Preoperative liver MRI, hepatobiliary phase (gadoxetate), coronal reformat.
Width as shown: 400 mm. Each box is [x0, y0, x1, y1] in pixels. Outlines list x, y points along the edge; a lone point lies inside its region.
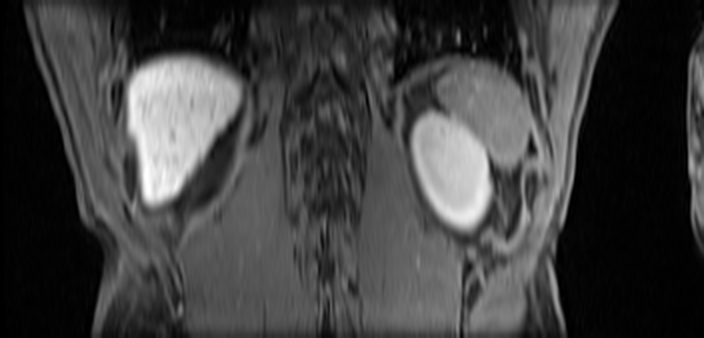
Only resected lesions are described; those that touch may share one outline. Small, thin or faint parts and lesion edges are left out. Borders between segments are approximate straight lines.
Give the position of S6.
Outline 134,143 207,143 207,146 204,152 197,154 193,172 187,183 179,186 177,194 162,205 147,205 140,194 140,186 144,183 138,157 140,149.
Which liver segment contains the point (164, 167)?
S6.
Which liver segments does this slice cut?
S6 and S7.